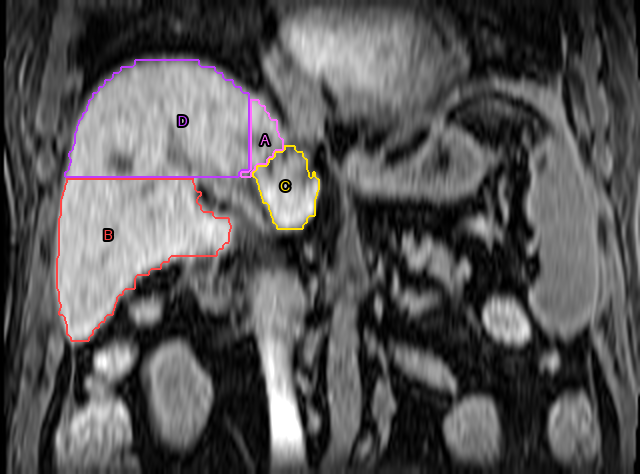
Liver MRI in the hepatobiliary phase after gadoxetic acid, coronal reformat, with regions outlined and lettered.
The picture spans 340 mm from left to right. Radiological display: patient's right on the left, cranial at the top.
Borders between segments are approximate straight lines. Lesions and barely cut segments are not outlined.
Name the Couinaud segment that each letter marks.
A: segment IV
B: segment V
C: segment I
D: segment VIII